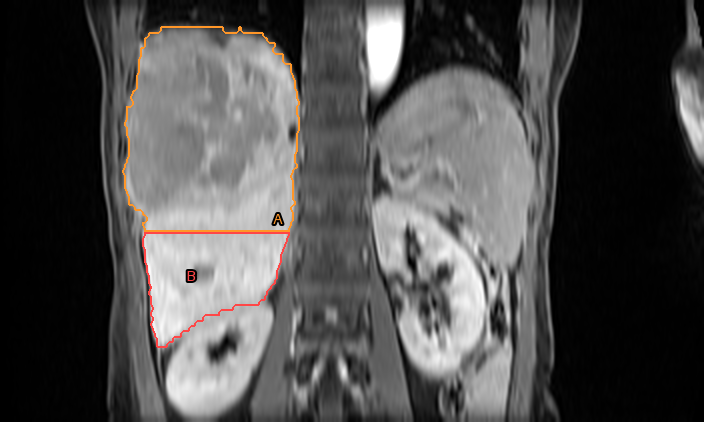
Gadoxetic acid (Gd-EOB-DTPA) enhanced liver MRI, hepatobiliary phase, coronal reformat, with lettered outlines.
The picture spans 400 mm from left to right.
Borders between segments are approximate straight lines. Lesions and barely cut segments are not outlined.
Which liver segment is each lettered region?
A: segment VII
B: segment VI